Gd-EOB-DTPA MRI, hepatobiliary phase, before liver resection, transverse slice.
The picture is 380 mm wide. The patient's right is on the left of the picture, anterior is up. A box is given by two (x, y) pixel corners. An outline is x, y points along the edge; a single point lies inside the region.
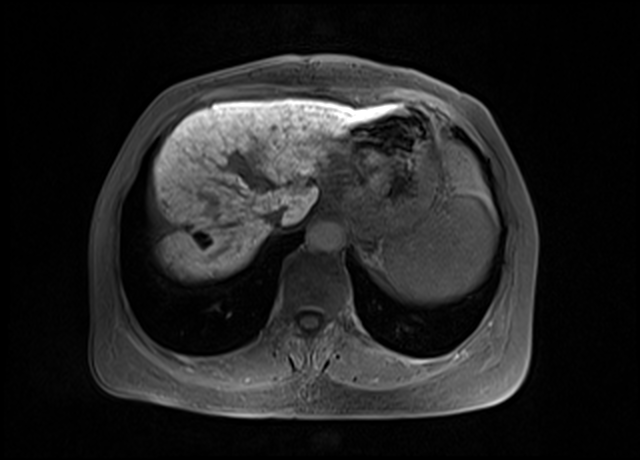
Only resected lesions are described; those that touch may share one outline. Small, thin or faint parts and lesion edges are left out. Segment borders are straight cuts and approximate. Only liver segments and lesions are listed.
Couinaud segment I: (258, 184)-(317, 225). Couinaud segment III: outline (274, 100) (317, 100) (352, 110) (375, 108) (390, 102) (397, 102) (399, 107) (350, 123) (341, 133) (326, 135) (321, 140) (313, 171) (278, 183) (268, 175) (238, 107) (238, 102). Couinaud segment IV occupies outline (228, 102) (237, 102) (243, 121) (259, 152) (258, 155) (255, 149) (236, 149) (227, 156) (225, 169) (239, 180) (239, 185) (235, 187) (218, 179) (183, 155) (164, 147) (166, 140) (184, 118) (194, 112). Couinaud segment VII: (160, 218)-(269, 277). Couinaud segment VIII lies at outline (162, 148) (197, 164) (218, 180) (233, 186) (238, 194) (257, 200) (263, 213) (259, 217) (195, 225) (172, 223) (160, 207) (154, 181) (154, 164).